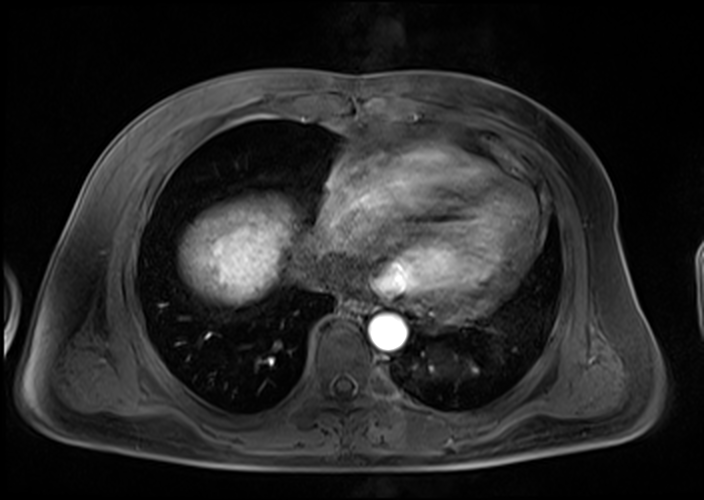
Gadoxetic acid (Gd-EOB-DTPA) enhanced liver MRI, hepatobiliary phase, transverse slice.
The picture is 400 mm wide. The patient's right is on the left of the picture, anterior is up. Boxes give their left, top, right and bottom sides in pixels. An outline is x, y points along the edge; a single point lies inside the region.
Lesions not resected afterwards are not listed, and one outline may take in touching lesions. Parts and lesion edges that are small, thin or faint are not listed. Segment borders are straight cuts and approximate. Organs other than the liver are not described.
S4 is seen at outline (254, 202) (275, 202) (287, 214) (293, 228) (293, 239) (285, 253) (283, 249) (272, 245) (255, 225) (236, 211). S8 is seen at outline (236, 212) (255, 226) (272, 246) (283, 250) (275, 271) (253, 289) (230, 289) (212, 279) (204, 265) (204, 244) (216, 224).
No lesion that was later resected is cut by this slice.